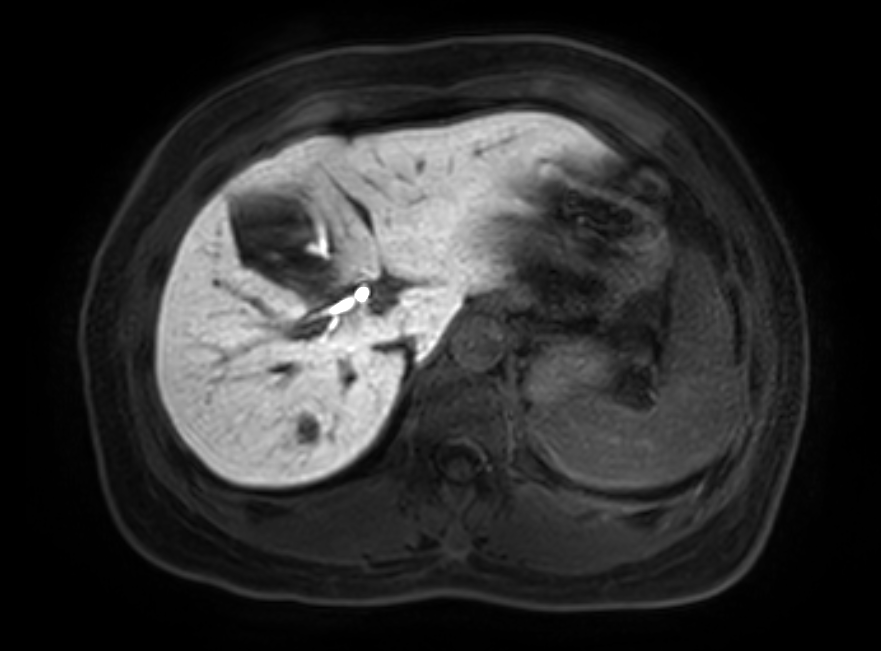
Liver MRI in the hepatobiliary phase after gadoxetic acid, transverse slice.
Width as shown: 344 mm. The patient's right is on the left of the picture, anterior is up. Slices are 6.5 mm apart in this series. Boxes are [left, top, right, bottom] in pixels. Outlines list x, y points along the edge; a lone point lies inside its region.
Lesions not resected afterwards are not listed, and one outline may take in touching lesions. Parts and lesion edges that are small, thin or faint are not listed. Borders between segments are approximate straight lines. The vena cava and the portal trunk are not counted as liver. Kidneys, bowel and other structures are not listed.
Liver: outline 507,112 568,120 596,149 553,158 522,183 517,206 490,225 494,277 463,296 428,353 414,360 416,345 404,336 374,348 397,357 401,370 389,409 369,441 329,472 292,483 241,482 212,468 178,430 156,368 163,295 199,214 230,179 305,141 349,143. The spleen occupies outline 687,252 705,260 728,322 731,424 679,474 641,484 585,477 542,442 536,430 540,408 551,400 595,397 643,419 660,410 675,343 679,260. The lesion occupies [297, 412, 320, 444], located in segment VI, longest diameter 14 mm here, darker than the surrounding parenchyma.